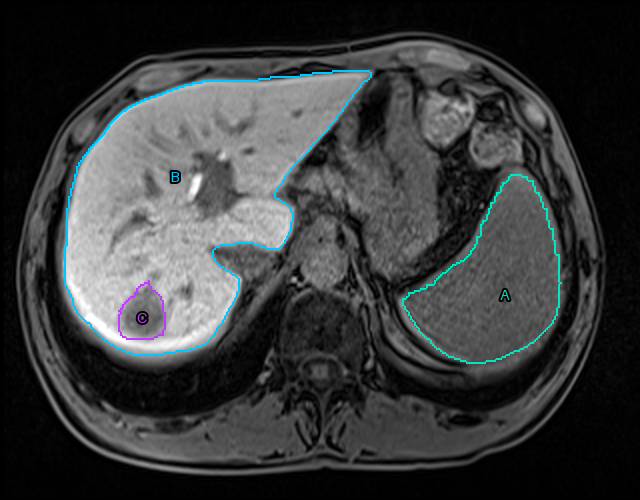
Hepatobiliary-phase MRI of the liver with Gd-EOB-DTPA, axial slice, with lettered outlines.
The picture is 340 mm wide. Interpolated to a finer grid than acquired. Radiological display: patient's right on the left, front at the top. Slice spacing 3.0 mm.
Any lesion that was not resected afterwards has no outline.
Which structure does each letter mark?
A: spleen
B: liver
C: liver lesion (later resected)